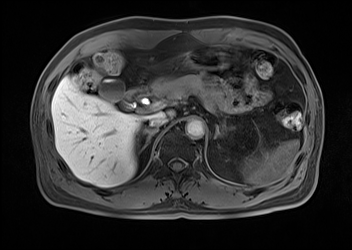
Gadoxetic acid (Gd-EOB-DTPA) enhanced liver MRI, hepatobiliary phase, axial slice.
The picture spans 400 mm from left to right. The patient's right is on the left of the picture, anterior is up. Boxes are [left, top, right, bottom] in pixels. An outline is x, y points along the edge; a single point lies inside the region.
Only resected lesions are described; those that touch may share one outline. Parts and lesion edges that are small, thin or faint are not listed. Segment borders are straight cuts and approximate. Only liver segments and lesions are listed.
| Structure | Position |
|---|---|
| segment I | outline 168,109 174,109 175,110 175,115 170,117 169,115 166,113 165,118 163,119 146,119 145,120 141,120 140,119 140,116 152,115 158,112 164,112 165,114 166,111 |
| segment V | [51, 76, 140, 135] |
| segment VI | [55, 130, 136, 187] |
No lesion that was later resected is cut by this slice.